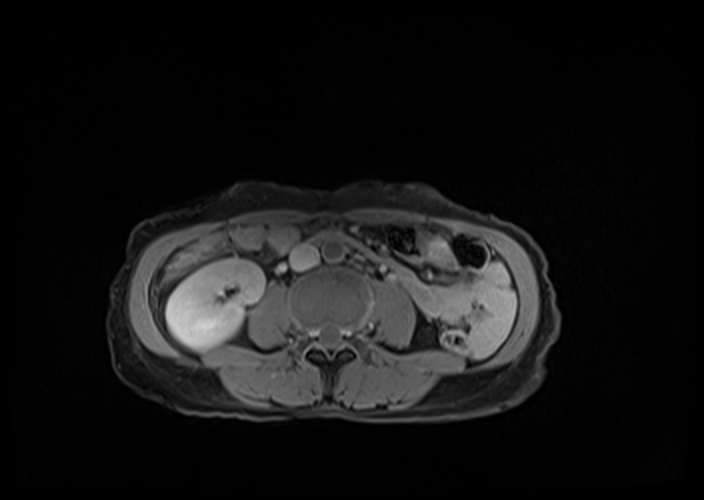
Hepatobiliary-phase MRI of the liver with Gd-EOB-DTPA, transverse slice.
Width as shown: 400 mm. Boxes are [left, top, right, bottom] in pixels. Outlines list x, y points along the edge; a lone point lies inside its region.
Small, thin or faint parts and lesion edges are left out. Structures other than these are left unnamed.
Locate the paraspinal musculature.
Right paraspinal musculature: [222, 360, 317, 407]. The left paraspinal musculature is seen at [332, 356, 431, 411].